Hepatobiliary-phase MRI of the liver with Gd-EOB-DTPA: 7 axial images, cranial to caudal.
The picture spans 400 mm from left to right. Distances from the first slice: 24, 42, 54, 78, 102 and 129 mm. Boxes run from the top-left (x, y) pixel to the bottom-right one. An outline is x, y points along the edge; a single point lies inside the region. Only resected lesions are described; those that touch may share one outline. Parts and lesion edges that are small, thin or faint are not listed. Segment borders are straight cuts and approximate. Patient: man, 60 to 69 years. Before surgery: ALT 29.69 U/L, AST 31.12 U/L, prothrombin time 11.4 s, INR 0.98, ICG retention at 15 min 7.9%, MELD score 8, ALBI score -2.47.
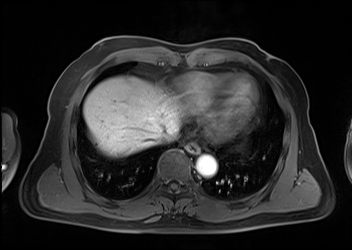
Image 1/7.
Cuts segments 4, 7 and 8.
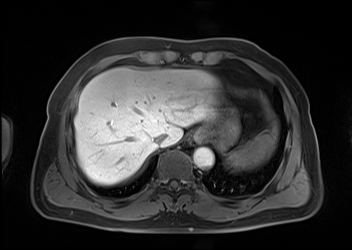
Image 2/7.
Cuts segments 1, 2, 4, 7 and 8.
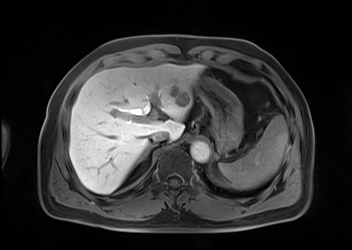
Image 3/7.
Cuts segments 1, 2, 4, 7 and 8. Lesion at (170, 84) to (190, 106), lying in segment 2, longest diameter 30 mm here, hypointense to the surrounding liver.
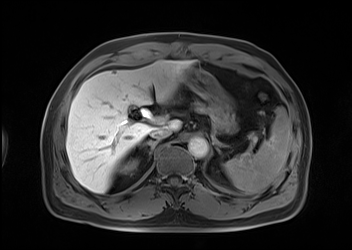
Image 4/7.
Cuts segments 1, 3, 4, 7 and 8.
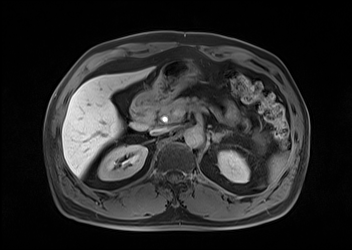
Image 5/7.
Cuts segments 4, 5 and 6.
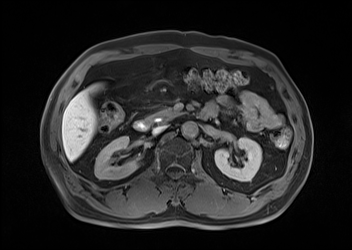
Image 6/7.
Cuts the liver.
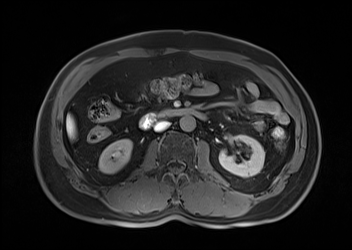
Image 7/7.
Cuts the liver.
Summary: lesion in segment 2 with extension into segment 3, up to 30 mm across; later resected. Histology of the resected specimen: hepatic metastasis.
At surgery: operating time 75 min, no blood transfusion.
No post-hepatectomy liver failure of grade B or C was recorded.